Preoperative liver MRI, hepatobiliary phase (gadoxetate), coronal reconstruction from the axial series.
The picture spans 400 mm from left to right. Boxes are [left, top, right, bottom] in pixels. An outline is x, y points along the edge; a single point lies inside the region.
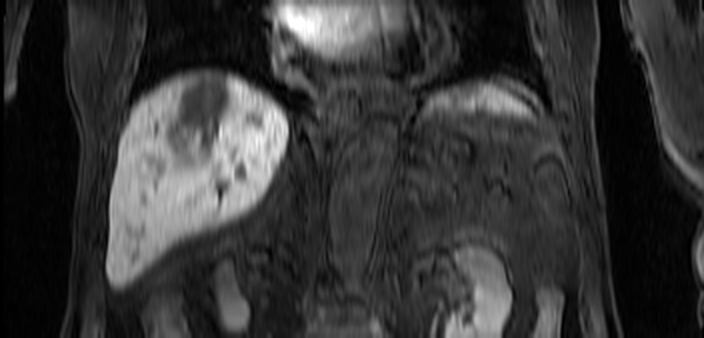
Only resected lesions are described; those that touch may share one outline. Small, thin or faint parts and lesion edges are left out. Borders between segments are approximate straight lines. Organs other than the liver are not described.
Segment II is seen at [430, 85, 533, 120]. Segment V occupies outline 115,179 179,180 179,183 165,184 162,189 147,189 145,194 127,194 124,200 115,200 110,205 112,180. Segment VI: outline 191,179 271,183 265,199 242,221 231,221 218,231 191,231 184,242 161,254 160,263 149,263 125,289 114,289 106,273 110,206 127,195 145,195 147,190 162,190 165,185. Segment VII lies at outline 201,79 240,79 243,85 260,90 275,106 281,107 287,141 271,179 192,178 188,172 192,154 186,143 194,141 208,114 204,98 206,85 200,83. Segment VIII occupies outline 181,74 227,75 227,78 199,80 205,85 203,98 207,114 193,141 185,143 191,154 187,170 191,178 117,179 114,170 120,138 138,101. Liver lesion: [168, 74, 231, 152], in segment VIII with extension into segment VII, measuring 48 mm on this slice, hypointense to the surrounding liver.